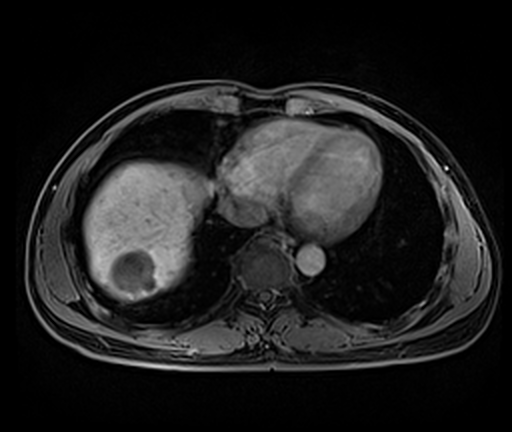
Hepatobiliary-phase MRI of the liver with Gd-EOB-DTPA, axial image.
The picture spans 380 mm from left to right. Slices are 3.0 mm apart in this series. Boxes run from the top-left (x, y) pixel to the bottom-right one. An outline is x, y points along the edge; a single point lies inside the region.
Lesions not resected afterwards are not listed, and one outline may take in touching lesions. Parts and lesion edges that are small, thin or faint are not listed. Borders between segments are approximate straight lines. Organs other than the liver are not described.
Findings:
- Segment IV: outline 132,164 155,164 156,166 179,168 197,182 197,185 203,190 203,195 200,197 175,183 170,183
- Segment VII: outline 182,234 187,234 185,265 169,285 154,289 147,295 120,297 100,283 92,273 92,270 104,264 137,254
- Segment VIII: outline 126,166 145,170 199,196 199,205 187,233 160,241 147,249 92,269 84,231 86,214 102,186
- Lesion: outline 128,250 145,250 153,256 157,264 155,289 130,293 116,289 110,283 112,260; located in segment VII; 39 mm across on this slice; hypointense to the surrounding liver